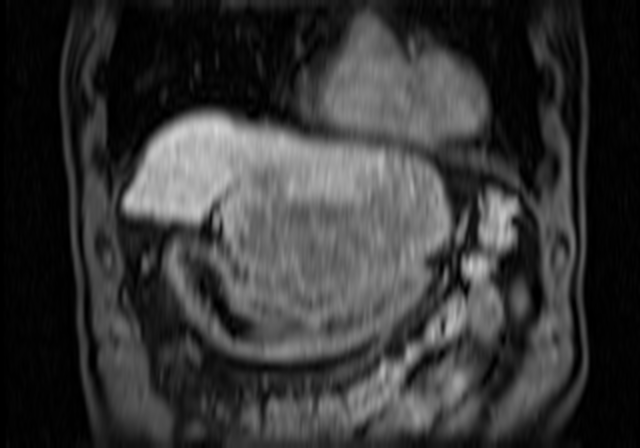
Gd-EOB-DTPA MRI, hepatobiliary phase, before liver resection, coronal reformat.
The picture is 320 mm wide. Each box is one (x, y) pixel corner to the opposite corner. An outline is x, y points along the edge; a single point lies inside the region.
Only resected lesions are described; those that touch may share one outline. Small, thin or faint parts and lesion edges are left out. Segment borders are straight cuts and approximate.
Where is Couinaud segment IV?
Outline 173,112 228,112 231,119 258,119 269,131 243,173 217,190 211,215 202,223 151,223 148,216 121,216 122,190 134,180 132,169 142,159 140,148.
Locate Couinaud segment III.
Outline 233,181 440,182 453,215 442,244 419,251 410,265 380,279 357,279 362,293 337,293 300,314 255,314 254,302 242,299 246,267 224,236 218,208 224,183.
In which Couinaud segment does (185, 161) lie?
Couinaud segment IV.
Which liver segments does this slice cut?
Couinaud segments II, III and IV.
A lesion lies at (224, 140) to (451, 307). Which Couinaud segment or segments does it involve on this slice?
Couinaud segment III, partly also Couinaud segment II.
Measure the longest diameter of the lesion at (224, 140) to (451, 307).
About 117 mm.
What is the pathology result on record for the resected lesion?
Hepatocellular carcinoma.